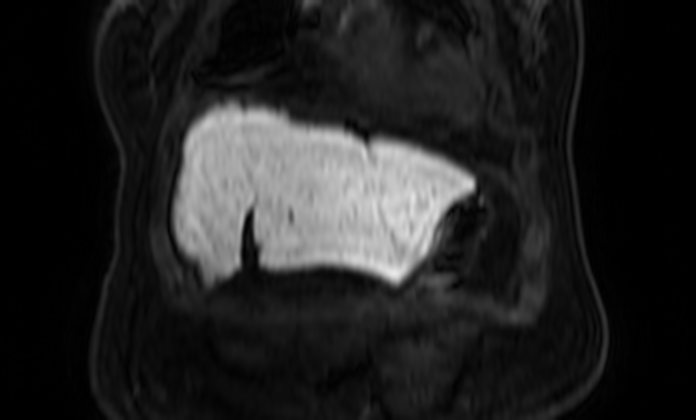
Gd-EOB-DTPA MRI, hepatobiliary phase, before liver resection, coronal reformatted image.
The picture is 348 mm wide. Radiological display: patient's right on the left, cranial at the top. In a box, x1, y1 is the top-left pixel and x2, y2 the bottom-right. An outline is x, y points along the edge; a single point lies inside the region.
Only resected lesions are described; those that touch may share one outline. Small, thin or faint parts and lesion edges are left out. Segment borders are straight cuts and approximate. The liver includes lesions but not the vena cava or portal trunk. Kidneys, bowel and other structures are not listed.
{"liver": "outline 225,108 241,112 264,108 297,128 334,128 361,144 375,140 406,144 460,168 471,177 475,190 447,205 427,258 398,283 328,263 263,267 258,253 264,249 252,226 254,209 249,207 239,237 241,270 207,287 200,261 184,254 178,233 172,230 172,209 194,129"}
This slice passes through no resected lesion.